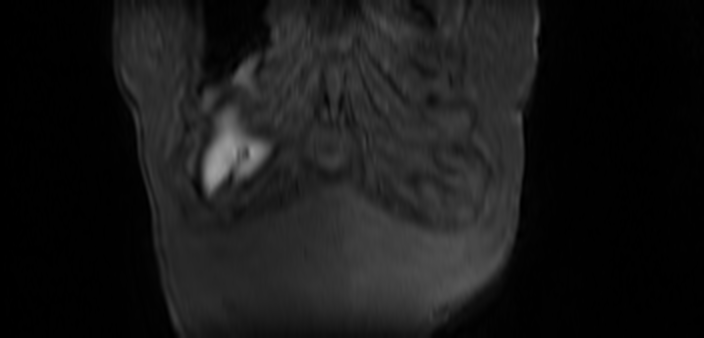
Preoperative liver MRI, hepatobiliary phase (gadoxetate), coronal reformat.
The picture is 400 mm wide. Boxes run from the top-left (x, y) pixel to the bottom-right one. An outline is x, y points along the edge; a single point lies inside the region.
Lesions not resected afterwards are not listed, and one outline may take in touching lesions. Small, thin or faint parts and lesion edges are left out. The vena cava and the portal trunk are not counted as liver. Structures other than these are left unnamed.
The liver is seen at outline 220,112 223,116 242,116 241,125 245,135 254,137 257,143 267,143 269,151 263,154 259,167 252,173 236,172 242,162 237,152 229,172 223,175 213,194 210,194 210,191 204,188 208,183 204,159 210,143 216,143 218,138 224,135 216,120.
No lesion that was later resected is cut by this slice.